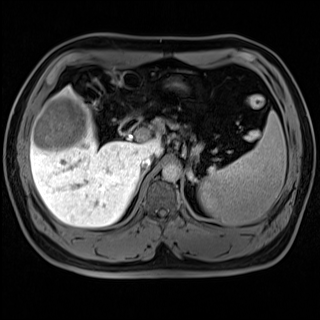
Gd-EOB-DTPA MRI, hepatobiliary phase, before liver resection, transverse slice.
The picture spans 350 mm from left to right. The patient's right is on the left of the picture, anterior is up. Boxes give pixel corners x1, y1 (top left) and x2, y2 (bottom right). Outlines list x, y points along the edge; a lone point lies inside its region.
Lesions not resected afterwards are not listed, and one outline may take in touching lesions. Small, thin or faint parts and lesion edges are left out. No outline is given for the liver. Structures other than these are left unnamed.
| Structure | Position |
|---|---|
| spleen | outline 271,113 275,115 281,132 284,153 284,174 279,193 273,203 257,218 236,224 225,222 209,213 203,206 198,195 200,186 206,178 229,167 258,145 |
| focal liver lesion | outline 67,91 72,94 72,96 83,106 86,112 89,126 88,133 84,140 89,144 89,146 86,149 74,147 60,152 41,151 33,143 33,131 37,119 53,99 58,98; 73 mm across on this slice |